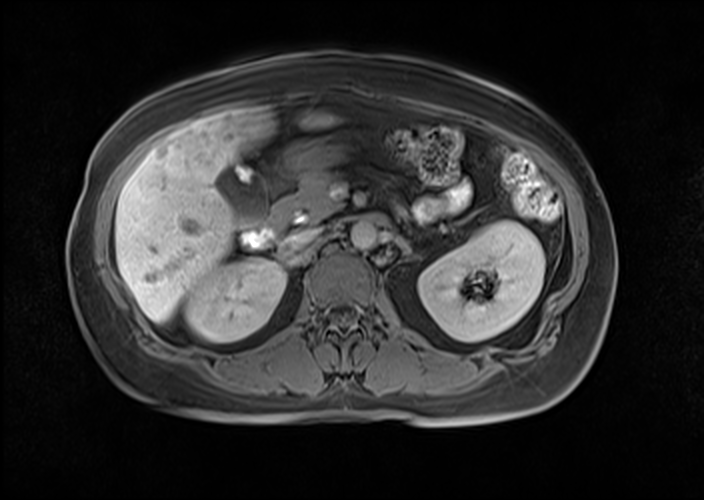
Preoperative liver MRI, hepatobiliary phase (gadoxetate), axial image.
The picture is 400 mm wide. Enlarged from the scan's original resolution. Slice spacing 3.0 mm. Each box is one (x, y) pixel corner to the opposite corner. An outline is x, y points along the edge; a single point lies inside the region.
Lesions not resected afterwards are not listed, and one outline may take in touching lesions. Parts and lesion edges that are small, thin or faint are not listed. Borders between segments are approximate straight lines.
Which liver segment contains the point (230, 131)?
Segment IV (left medial section).
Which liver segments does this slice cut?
Segments IV, V and VI.
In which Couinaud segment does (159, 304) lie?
Segment VI (right posterior section, inferior).